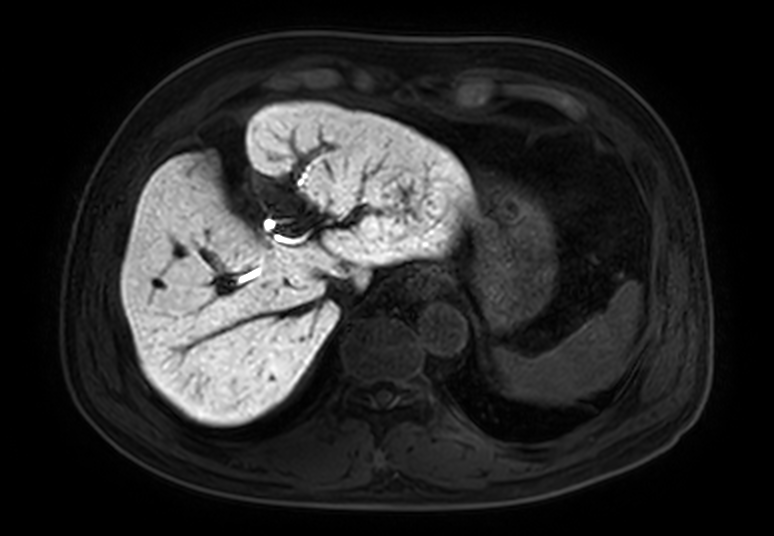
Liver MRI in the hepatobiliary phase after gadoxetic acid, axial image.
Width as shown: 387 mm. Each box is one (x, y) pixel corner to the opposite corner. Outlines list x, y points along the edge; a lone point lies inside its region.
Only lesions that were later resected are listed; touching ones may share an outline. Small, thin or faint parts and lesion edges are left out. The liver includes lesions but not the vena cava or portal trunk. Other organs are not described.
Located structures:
- Liver: (124, 110) to (463, 423)
- Spleen: outline 630,280 639,284 635,335 631,336 617,371 599,389 590,389 587,395 576,395 569,401 546,401 516,395 502,383 494,363 496,348 530,360 557,352 590,318 605,312 614,294
- Liver lesion: (376, 170) to (447, 239); longest diameter 39 mm here